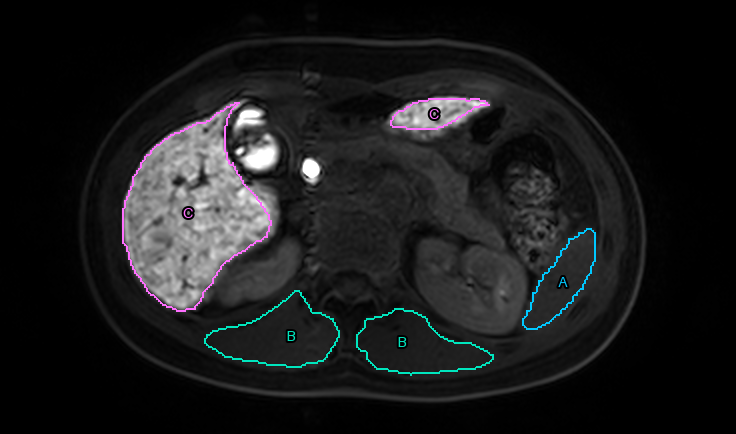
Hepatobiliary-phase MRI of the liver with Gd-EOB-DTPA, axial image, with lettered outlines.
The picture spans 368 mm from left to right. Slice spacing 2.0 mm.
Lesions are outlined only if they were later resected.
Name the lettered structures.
A: spleen
B: paraspinal muscle group (erector spinae)
C: liver